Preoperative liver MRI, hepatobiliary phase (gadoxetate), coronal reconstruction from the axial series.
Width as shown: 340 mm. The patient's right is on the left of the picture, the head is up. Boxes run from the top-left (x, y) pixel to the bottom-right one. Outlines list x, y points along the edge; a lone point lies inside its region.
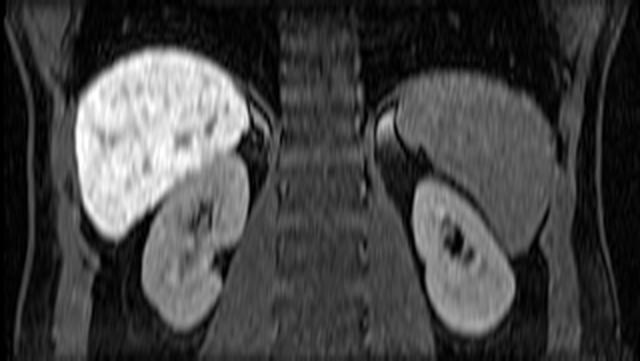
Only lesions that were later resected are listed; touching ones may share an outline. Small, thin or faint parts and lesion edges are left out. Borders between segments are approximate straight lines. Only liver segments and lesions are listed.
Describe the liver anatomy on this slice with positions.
Segment 6 occupies outline 76,130 241,130 241,133 224,157 211,157 208,163 191,168 183,179 169,185 152,208 131,221 122,236 105,236 88,212 82,195. Segment 7 lies at outline 151,45 170,45 173,51 204,56 207,62 226,73 245,102 245,128 76,129 80,102 94,80 114,68 121,56 148,51.